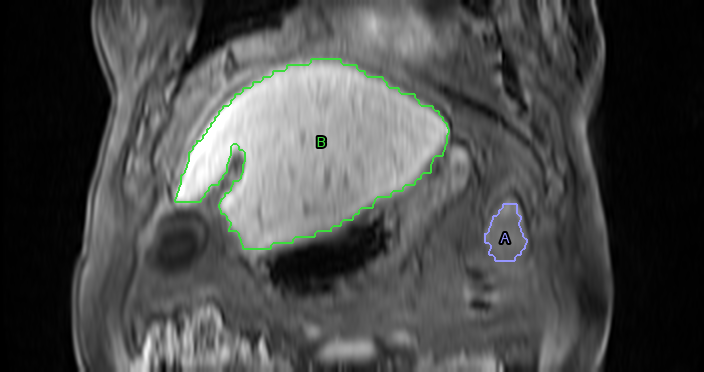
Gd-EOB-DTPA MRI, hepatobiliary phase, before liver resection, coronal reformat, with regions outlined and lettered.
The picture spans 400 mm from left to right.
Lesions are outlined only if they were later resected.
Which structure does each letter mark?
A: spleen
B: liver